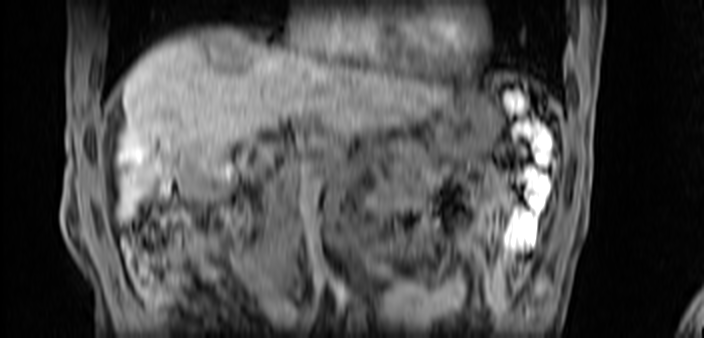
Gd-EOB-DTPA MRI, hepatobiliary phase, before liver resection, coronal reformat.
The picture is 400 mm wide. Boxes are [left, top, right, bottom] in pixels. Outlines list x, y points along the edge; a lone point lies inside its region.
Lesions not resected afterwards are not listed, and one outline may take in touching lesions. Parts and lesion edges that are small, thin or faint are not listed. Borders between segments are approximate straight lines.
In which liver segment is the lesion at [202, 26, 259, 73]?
Segment IV.
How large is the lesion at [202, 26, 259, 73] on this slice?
About 34 mm.
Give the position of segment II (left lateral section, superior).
Outline 320,74 362,74 365,79 380,79 383,85 439,85 449,91 447,104 444,110 421,115 408,126 329,126 314,114 322,93.
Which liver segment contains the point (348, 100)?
Segment II (left lateral section, superior).
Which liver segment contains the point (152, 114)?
Segment VIII (right anterior section, superior).
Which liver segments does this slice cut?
Segments II, IV, V and VIII.
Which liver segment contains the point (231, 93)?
Segment IV (left medial section).